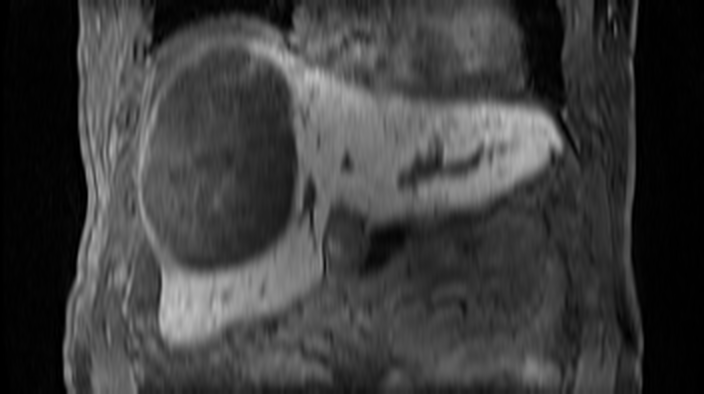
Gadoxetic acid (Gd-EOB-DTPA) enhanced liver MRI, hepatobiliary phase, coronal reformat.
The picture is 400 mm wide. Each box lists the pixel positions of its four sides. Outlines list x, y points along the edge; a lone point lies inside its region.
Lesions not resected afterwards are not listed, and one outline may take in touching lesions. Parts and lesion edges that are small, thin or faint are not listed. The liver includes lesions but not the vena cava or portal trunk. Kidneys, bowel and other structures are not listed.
The liver occupies outline (211, 12) (264, 18) (299, 62) (355, 92) (409, 105) (530, 105) (563, 136) (545, 170) (531, 173) (545, 183) (523, 178) (486, 208) (382, 221) (333, 202) (308, 294) (274, 313) (223, 319) (219, 337) (198, 350) (169, 350) (136, 149) (158, 90) (162, 38). Focal liver lesion: outline (199, 49) (256, 49) (285, 69) (295, 100) (301, 180) (295, 226) (278, 251) (242, 276) (169, 276) (154, 250) (140, 201) (152, 93) (160, 90) (161, 74) (190, 68) (184, 56), measuring 138 mm on this slice, hypointense relative to the liver.